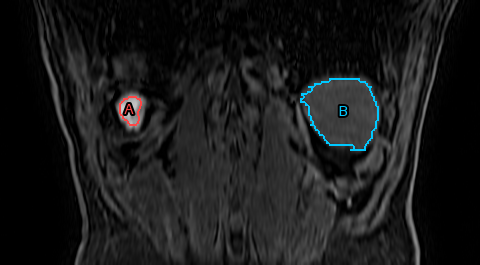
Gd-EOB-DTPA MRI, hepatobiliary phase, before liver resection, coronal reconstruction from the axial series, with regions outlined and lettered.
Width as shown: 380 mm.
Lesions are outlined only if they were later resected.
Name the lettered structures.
A: liver
B: spleen